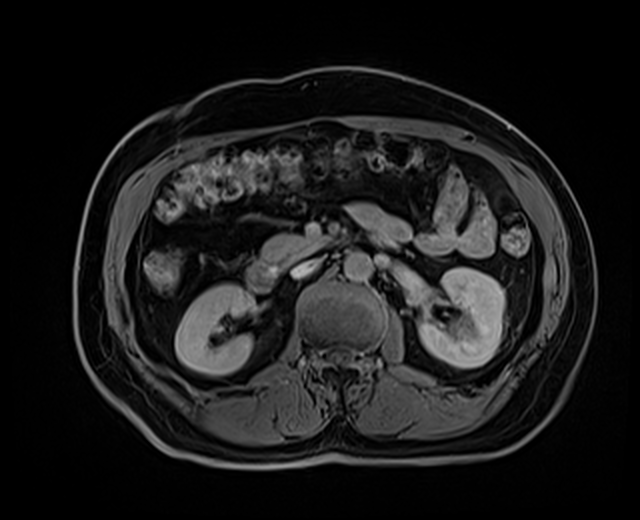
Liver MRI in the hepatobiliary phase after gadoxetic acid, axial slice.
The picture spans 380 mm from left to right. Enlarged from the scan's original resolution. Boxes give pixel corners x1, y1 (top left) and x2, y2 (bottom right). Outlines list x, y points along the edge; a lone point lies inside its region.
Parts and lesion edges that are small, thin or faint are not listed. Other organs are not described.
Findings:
- Right paraspinal muscle group (erector spinae): outline 292,380 301,380 310,390 312,386 331,386 337,396 329,406 327,421 311,433 286,437 277,445 246,443 224,435 206,411 210,402 259,400 276,386
- Left paraspinal muscle group (erector spinae): outline 384,378 405,384 408,388 433,392 442,398 461,396 475,400 479,404 477,417 463,429 435,437 360,431 354,419 354,406 346,401 344,390 360,384 375,388